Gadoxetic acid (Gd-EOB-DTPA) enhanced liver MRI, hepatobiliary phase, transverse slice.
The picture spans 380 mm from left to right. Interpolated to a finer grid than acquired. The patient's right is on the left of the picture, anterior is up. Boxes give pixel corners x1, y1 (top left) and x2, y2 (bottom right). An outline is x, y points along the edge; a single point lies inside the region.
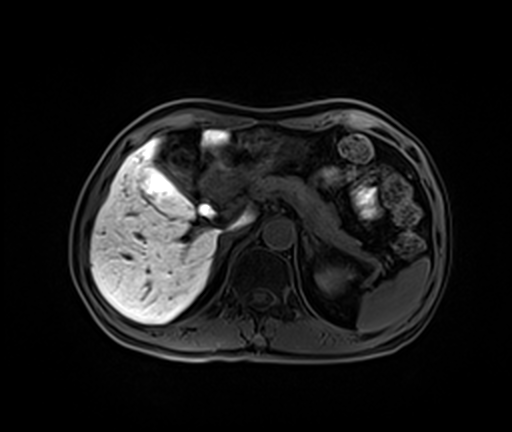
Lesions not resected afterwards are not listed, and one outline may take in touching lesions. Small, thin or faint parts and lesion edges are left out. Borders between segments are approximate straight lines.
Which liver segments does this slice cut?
Couinaud segments I, III, IV, V and VI.
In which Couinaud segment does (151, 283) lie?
Couinaud segment VI.
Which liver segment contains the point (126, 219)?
Couinaud segment V.
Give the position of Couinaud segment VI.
x1=90 y1=242 x2=215 y2=323.